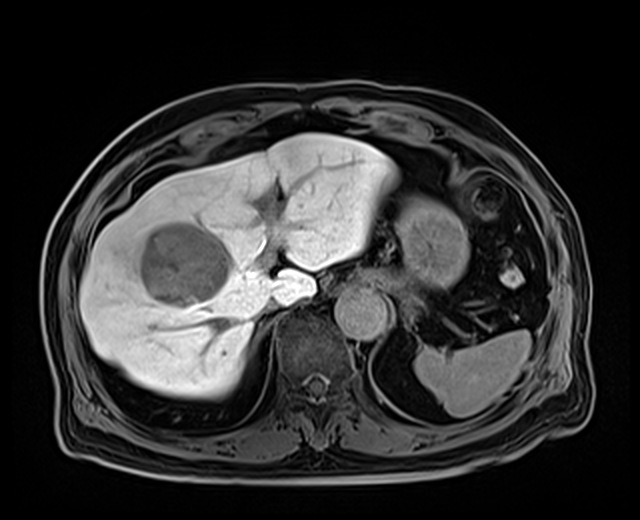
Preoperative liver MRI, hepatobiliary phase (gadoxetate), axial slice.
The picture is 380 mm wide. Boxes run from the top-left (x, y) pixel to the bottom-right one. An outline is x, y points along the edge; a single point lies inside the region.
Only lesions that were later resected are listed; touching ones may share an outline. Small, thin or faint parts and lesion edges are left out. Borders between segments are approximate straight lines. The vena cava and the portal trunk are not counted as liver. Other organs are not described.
Findings:
- Liver: outline 298,132 331,132 361,140 393,158 399,181 363,251 323,269 306,271 317,282 311,297 300,297 289,305 270,297 251,314 253,323 245,340 241,377 235,389 221,399 198,401 152,393 130,383 115,365 94,355 78,302 88,250 102,226 168,174 263,152
- Spleen: outline 520,332 525,332 529,338 529,357 521,366 519,375 509,387 471,415 452,415 444,409 444,404 420,381 418,370 414,369 424,350 453,356
- Lesion: outline 166,222 197,224 213,232 233,256 231,277 207,303 166,307 150,299 140,273 142,246 146,238; lying in segment VIII; measuring 56 mm on this slice; darker than the surrounding parenchyma